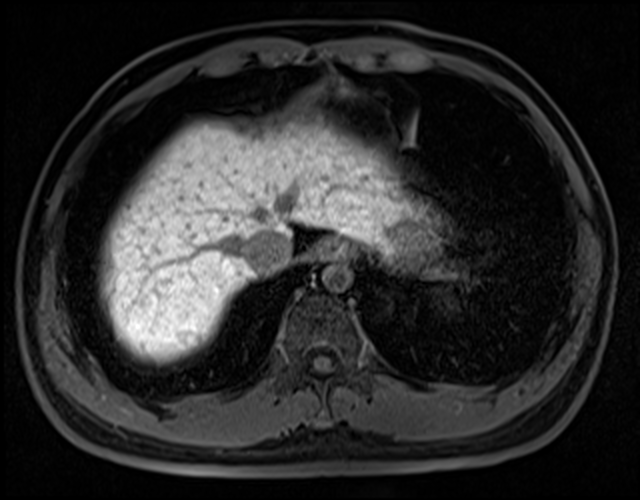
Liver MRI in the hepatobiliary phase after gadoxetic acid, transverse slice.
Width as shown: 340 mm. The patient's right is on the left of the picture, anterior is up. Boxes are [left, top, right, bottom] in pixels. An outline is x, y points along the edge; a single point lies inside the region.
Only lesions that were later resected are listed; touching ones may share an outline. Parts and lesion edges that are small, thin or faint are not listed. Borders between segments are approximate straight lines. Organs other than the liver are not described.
{"segment II (left lateral section, superior)": "outline 316,124 375,152 389,166 403,197 435,232 437,253 423,267 404,267 375,245 347,233 296,221 298,128", "segment IV (left medial section)": "outline 200,122 223,124 240,134 263,134 286,126 297,128 295,221 290,219 277,227 268,225 178,137 182,130", "segment VII (right posterior section, superior)": "outline 162,246 239,246 239,255 249,266 251,277 227,296 211,331 201,341 171,357 158,359 138,353 120,337 104,289 104,278 108,250", "segment VIII (right anterior section, superior)": "outline 176,136 269,227 252,233 239,245 108,249 110,230 118,212 158,152", "focal liver lesion": "outline 402,210 407,210 410,220 425,220 429,233 437,240 437,253 423,267 400,265 384,235 384,226 393,226; in segment II; longest diameter 32 mm here; darker than the surrounding parenchyma"}